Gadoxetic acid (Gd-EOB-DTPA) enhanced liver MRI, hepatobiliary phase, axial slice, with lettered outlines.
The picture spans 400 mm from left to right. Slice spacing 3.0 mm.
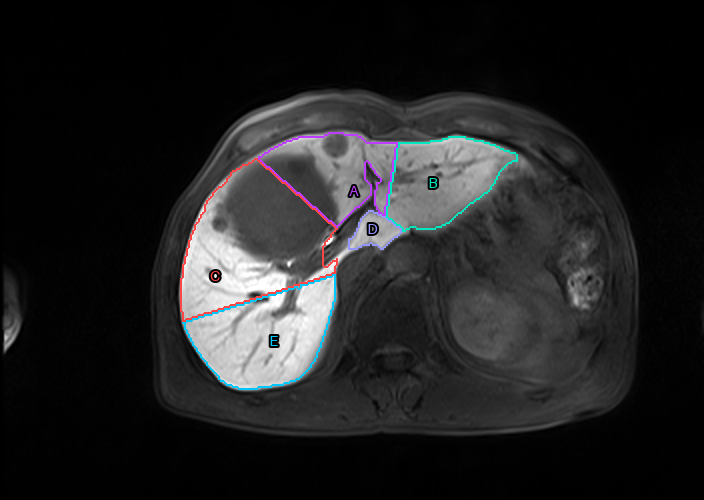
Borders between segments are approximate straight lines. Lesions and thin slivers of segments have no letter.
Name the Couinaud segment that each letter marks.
A: segment IV (left medial section)
B: segment III (left lateral section, inferior)
C: segment V (right anterior section, inferior)
D: segment I (caudate lobe)
E: segment VI (right posterior section, inferior)